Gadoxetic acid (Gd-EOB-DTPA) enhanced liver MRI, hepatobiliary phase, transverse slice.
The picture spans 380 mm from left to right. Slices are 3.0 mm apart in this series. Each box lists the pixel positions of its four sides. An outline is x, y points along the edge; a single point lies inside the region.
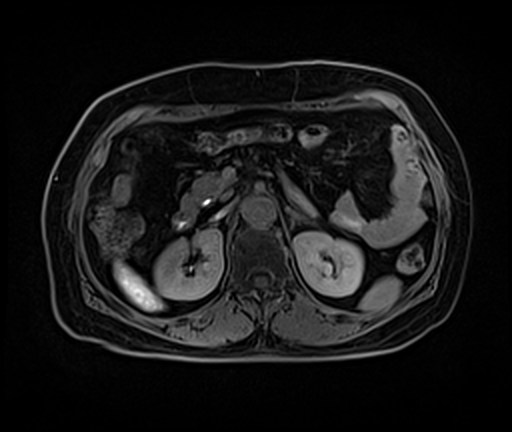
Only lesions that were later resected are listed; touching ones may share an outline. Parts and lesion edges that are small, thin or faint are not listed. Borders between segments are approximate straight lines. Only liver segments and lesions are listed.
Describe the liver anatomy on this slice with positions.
S6: outline (130, 274) (133, 274) (136, 278) (139, 278) (141, 283) (159, 300) (159, 303) (161, 304) (159, 309) (144, 309) (126, 293) (126, 290) (122, 287) (122, 284) (118, 278) (123, 278) (124, 276) (129, 276).